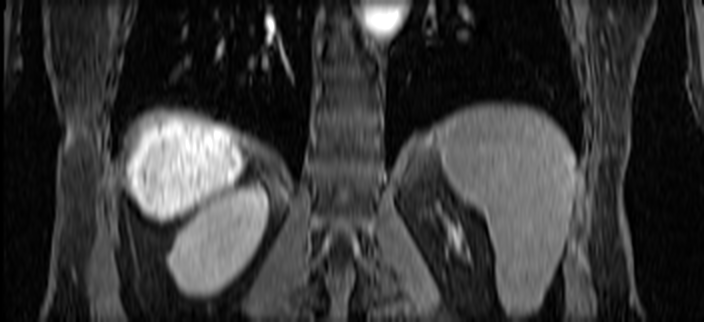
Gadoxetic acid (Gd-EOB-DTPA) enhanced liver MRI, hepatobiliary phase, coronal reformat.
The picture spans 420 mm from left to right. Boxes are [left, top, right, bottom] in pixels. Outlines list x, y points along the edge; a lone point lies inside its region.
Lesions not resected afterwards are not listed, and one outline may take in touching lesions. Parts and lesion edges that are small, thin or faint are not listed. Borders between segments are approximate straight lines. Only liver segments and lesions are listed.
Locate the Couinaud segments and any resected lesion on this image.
Segment VI occupies outline 128,161 243,161 243,164 241,174 233,184 223,185 218,195 209,195 192,210 183,210 181,215 173,215 171,220 152,220 140,209 132,192 126,189. Segment VII lies at outline 171,111 186,111 189,116 206,116 221,126 232,126 239,142 237,149 245,159 127,160 126,157 132,156 140,144 148,117 168,116.